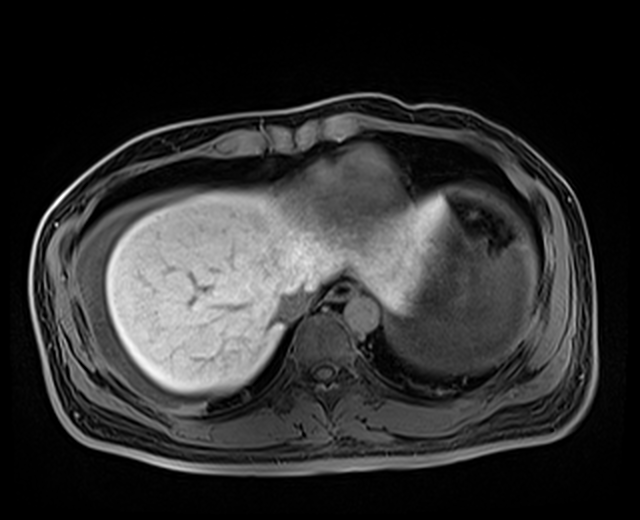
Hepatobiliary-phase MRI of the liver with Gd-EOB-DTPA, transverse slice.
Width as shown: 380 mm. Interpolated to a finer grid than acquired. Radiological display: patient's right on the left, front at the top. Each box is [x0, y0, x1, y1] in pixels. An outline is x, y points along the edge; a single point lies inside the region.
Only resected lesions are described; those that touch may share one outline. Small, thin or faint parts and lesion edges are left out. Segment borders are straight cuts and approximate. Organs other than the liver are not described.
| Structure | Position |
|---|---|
| segment II (left lateral section, superior) | outline 432,198 443,200 445,219 423,262 409,305 403,311 386,305 349,267 338,269 313,287 304,285 304,250 298,224 323,234 328,240 357,244 380,224 |
| segment IV (left medial section) | outline 222,190 265,192 281,200 299,230 303,250 303,285 278,295 152,217 154,212 192,196 |
| segment VII (right posterior section, superior) | [120, 318, 281, 391] |
| segment VIII (right anterior section, superior) | outline 146,216 151,216 168,230 277,294 279,299 273,315 169,329 118,331 108,303 108,266 124,234 |
No resected lesion lies on this slice.